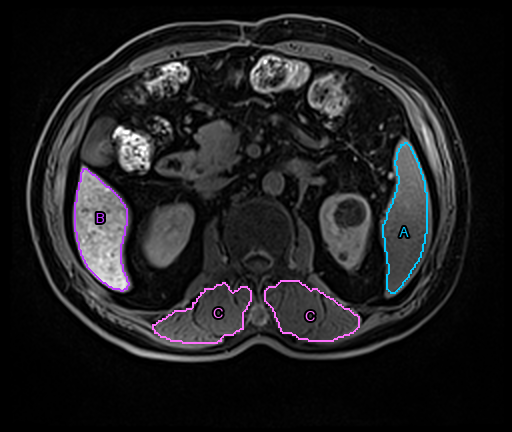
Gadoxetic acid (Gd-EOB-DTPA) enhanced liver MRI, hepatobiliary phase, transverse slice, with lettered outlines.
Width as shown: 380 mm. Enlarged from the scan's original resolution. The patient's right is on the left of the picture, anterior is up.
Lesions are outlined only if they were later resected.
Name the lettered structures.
A: spleen
B: liver
C: paraspinal muscle group (erector spinae)